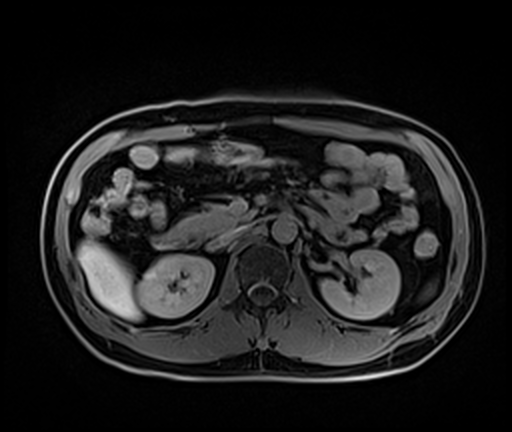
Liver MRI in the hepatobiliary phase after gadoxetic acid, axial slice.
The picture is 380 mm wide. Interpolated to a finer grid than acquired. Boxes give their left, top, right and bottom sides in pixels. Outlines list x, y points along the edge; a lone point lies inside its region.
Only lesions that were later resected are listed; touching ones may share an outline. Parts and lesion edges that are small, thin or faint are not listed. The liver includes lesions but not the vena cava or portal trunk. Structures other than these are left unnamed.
The liver occupies outline (88, 242) (95, 242) (107, 248) (116, 258) (127, 264) (131, 274) (129, 295) (141, 317) (128, 319) (116, 315) (106, 309) (92, 293) (92, 280) (88, 270) (78, 259) (80, 248). The spleen lies at left=418, top=282, right=439, bottom=297. Right paraspinal muscle group: left=140, top=312, right=257, bottom=363. The left paraspinal muscle group lies at left=268, top=310, right=381, bottom=363.